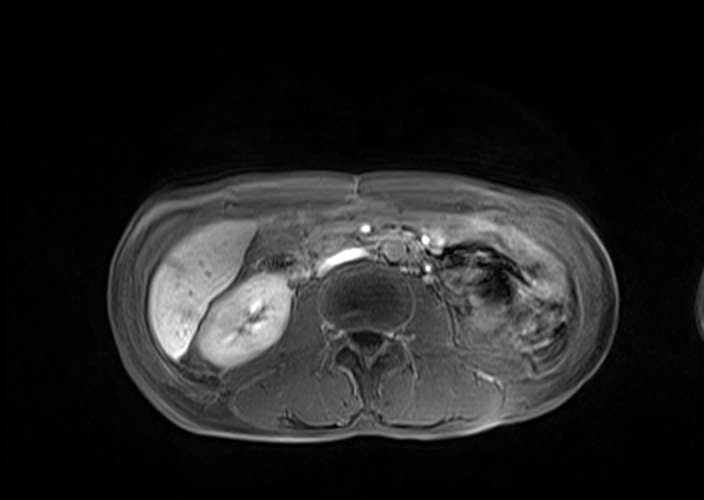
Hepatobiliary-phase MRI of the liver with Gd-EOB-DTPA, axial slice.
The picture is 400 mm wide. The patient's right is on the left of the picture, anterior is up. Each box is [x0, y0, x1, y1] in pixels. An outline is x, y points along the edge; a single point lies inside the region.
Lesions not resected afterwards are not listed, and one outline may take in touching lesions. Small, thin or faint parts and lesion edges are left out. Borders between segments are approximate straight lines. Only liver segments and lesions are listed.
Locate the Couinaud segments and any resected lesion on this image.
Couinaud segment V: outline 220,222 257,222 257,233 245,248 243,261 231,283 205,307 150,319 152,282 164,256 194,232. Couinaud segment VI occupies outline 198,308 205,308 205,313 201,316 187,349 177,359 168,357 152,329 150,320. Liver lesion 1 lies at outline 176,270 179,270 183,274 183,277 181,279 176,279 174,277 174,272, in Couinaud segment V, 6 mm across on this slice. Liver lesion 2 lies at outline 186,312 189,312 193,316 193,321 191,323 186,323 184,321 184,314, in Couinaud segment VI, longest diameter 7 mm here.